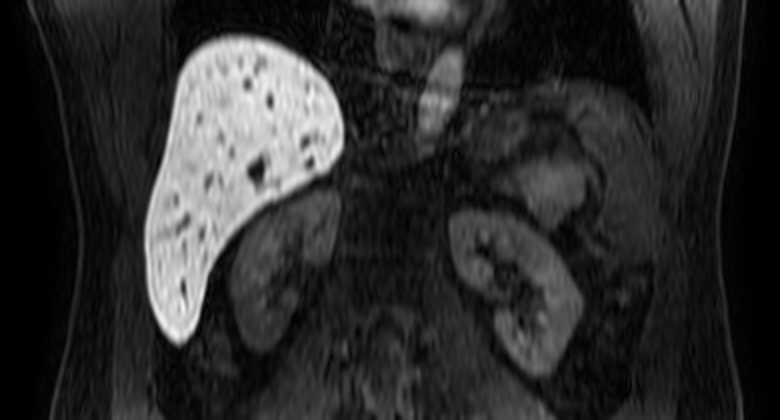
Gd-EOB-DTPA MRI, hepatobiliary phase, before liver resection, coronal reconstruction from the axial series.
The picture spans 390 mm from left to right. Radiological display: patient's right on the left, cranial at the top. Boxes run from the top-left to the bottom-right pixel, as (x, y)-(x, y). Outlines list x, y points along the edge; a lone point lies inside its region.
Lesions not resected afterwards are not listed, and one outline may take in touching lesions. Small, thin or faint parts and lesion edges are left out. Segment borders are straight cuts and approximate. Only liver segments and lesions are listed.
Couinaud segment VI lies at (193, 213). Couinaud segment VII lies at (242, 101).
No lesion that was later resected is cut by this slice.